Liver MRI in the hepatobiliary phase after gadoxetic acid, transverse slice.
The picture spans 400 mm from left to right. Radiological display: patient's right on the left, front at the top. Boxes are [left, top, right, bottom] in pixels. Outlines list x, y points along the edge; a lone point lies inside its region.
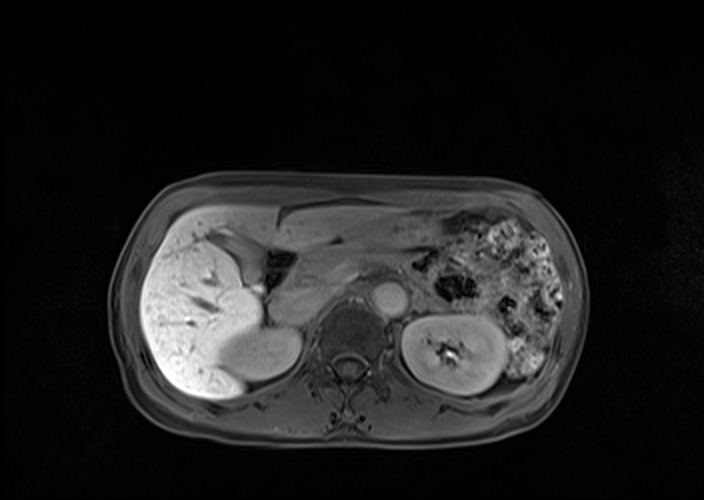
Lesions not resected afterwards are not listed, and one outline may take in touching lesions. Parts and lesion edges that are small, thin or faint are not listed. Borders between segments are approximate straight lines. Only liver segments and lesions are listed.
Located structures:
- Segment 3: (305, 228)
- Segment 4: (257, 223)
- Segment 5: (193, 302)
- Segment 6: (202, 377)
No lesion that was later resected is cut by this slice.